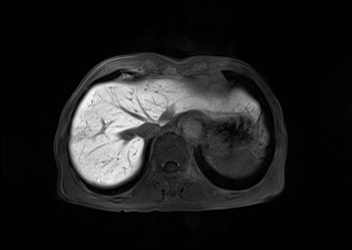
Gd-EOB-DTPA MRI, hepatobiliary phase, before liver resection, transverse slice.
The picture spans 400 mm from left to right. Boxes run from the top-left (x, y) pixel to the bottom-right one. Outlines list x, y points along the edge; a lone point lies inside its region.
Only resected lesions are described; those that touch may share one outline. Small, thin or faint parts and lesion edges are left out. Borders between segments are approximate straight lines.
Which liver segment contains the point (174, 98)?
Segment II.
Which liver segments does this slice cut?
Segments II, IV, VII and VIII.